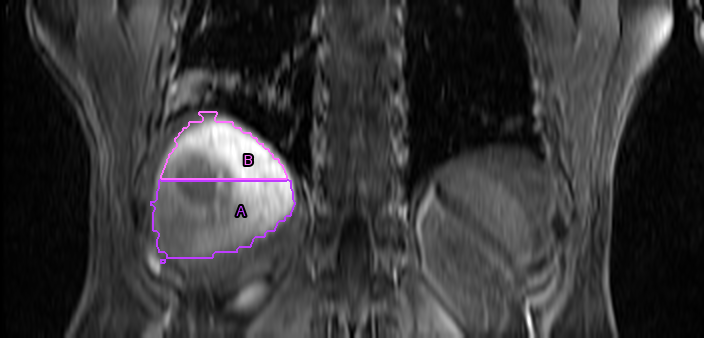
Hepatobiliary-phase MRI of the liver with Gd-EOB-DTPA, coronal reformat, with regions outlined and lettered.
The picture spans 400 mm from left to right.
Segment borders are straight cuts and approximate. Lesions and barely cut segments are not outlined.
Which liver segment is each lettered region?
A: segment VI
B: segment VII